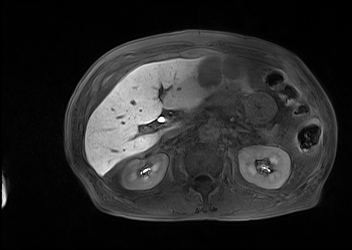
Liver MRI in the hepatobiliary phase after gadoxetic acid, axial slice.
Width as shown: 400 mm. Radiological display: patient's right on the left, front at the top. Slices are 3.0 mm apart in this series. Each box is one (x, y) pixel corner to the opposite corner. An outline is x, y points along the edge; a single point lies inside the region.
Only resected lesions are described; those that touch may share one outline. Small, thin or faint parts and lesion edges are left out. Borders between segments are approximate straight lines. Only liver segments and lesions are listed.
Segment 3 lies at (189, 82). Segment 4 lies at (144, 84). Segment 5 lies at (120, 112). Segment 6 lies at (103, 150). The liver lesion lies at (197, 57) to (244, 92), in segment 3, 58 mm across on this slice, darker than the surrounding parenchyma.